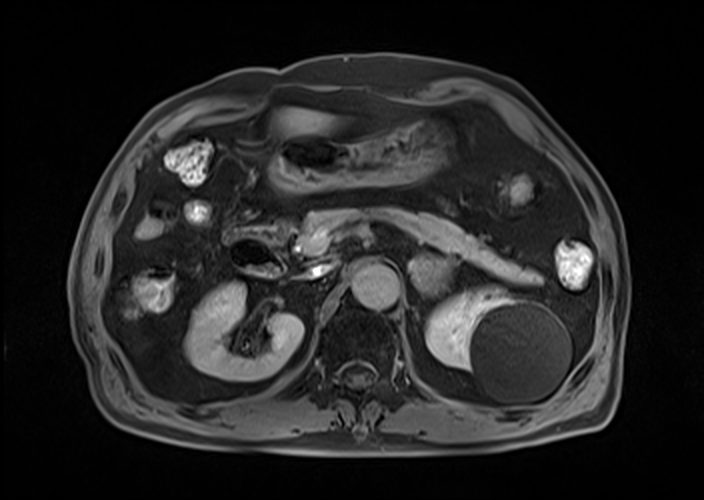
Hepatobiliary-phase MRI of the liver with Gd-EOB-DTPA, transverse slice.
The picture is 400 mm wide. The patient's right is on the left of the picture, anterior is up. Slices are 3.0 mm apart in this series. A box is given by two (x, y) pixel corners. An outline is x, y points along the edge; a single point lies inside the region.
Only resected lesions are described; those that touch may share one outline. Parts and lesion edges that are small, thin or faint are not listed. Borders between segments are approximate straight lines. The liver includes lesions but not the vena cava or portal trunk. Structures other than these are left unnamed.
Liver: (278, 108)-(335, 131). The right paraspinal musculature is seen at (208, 402)-(355, 437). The left paraspinal musculature lies at outline (372, 402) (388, 416) (409, 402) (426, 412) (452, 418) (479, 416) (496, 424) (513, 424) (524, 418) (529, 421) (515, 431) (493, 437) (424, 439) (419, 433) (376, 433) (384, 421) (381, 413) (368, 429) (364, 410).
No lesion that was later resected is cut by this slice.